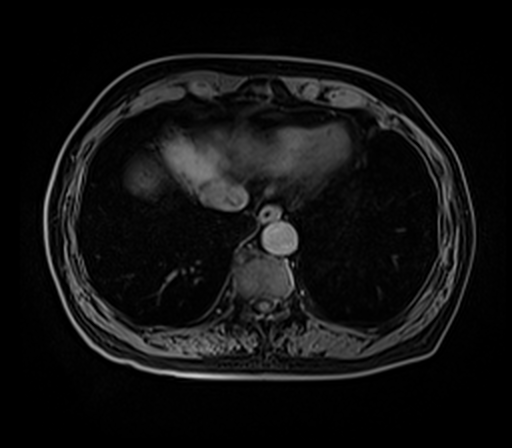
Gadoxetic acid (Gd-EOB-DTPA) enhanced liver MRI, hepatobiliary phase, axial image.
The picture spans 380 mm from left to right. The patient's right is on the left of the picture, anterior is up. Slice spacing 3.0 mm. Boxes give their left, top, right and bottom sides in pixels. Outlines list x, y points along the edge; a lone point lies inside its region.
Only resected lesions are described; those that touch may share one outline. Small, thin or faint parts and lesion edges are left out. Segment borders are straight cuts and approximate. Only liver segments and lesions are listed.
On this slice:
- Segment IV (left medial section): (206, 161)
- Segment VIII (right anterior section, superior): (174, 160)
No resected lesion lies on this slice.